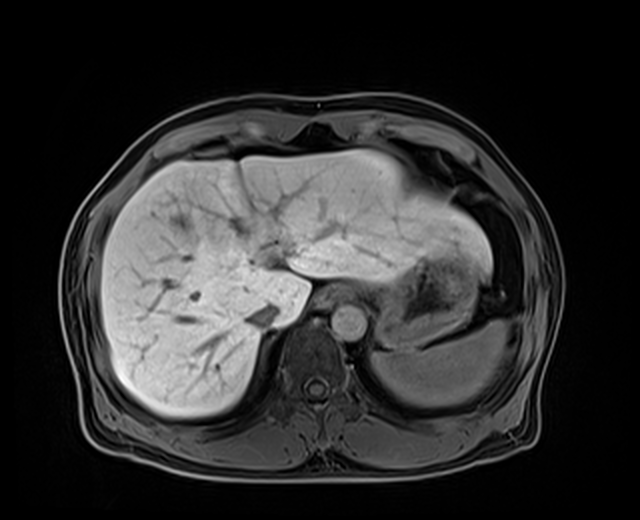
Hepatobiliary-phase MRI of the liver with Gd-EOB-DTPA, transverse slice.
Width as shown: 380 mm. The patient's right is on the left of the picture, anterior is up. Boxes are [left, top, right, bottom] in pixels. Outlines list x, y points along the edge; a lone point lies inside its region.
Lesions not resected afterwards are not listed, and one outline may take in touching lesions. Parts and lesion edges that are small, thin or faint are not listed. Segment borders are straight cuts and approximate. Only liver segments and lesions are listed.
Segment I (caudate lobe) occupies [262, 268, 311, 327]. Segment II (left lateral section, superior) occupies [266, 150, 491, 285]. Segment IV (left medial section) lies at outline 248,156 265,156 267,166 275,267 261,274 263,299 128,203 146,182 180,160 227,162. Segment VII (right posterior section, superior) occupies [102, 318, 263, 419]. Segment VIII (right anterior section, superior) occupies outline 126,200 132,208 261,298 263,307 245,318 249,325 102,317 100,266 104,238.
No resected lesion lies on this slice.